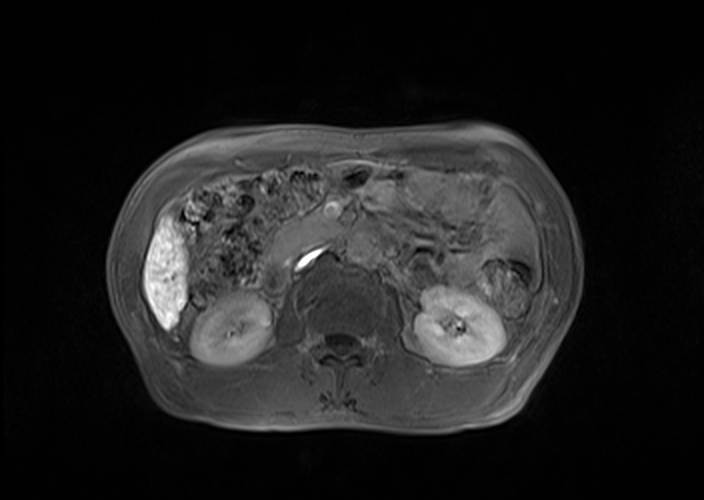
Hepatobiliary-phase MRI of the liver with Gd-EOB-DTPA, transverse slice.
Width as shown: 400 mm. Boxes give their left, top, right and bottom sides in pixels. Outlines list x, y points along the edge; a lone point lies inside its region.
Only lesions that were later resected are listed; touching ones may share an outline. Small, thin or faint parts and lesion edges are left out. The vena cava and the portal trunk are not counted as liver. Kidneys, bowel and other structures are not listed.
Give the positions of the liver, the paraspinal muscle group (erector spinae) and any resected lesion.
The liver is seen at left=144, top=216, right=189, bottom=329. The right paraspinal muscle group (erector spinae) lies at (283, 388). Left paraspinal muscle group (erector spinae): (397, 390).
This slice passes through no resected lesion.